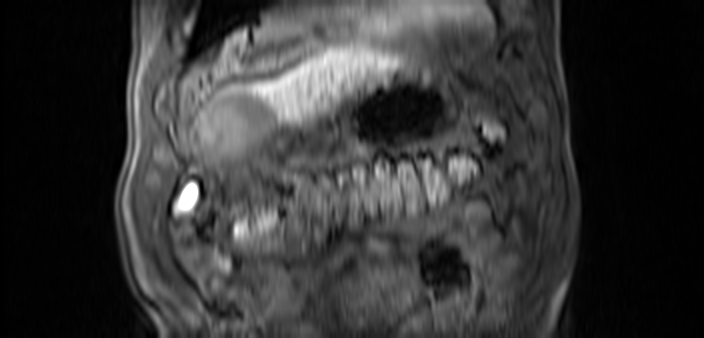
Gd-EOB-DTPA MRI, hepatobiliary phase, before liver resection, coronal reformatted image.
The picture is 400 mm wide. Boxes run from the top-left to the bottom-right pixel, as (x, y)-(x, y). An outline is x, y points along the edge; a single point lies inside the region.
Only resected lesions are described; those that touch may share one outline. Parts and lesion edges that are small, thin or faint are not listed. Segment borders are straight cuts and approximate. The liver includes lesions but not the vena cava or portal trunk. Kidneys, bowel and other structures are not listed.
The liver lies at outline (335, 42) (370, 42) (373, 48) (398, 53) (399, 67) (373, 83) (359, 83) (311, 120) (283, 120) (271, 151) (254, 163) (209, 163) (206, 157) (196, 157) (190, 138) (196, 125) (194, 117) (202, 114) (203, 106) (227, 90) (246, 90) (248, 85) (262, 85) (265, 79) (278, 79). The hepatic lesion occupies outline (244, 91) (279, 107) (277, 141) (263, 157) (253, 157) (250, 163) (213, 163) (210, 157) (196, 157) (192, 128) (198, 125) (196, 117) (202, 114) (202, 107) (217, 95) (242, 95), in segment 4, 55 mm across on this slice, hypointense to the surrounding liver.